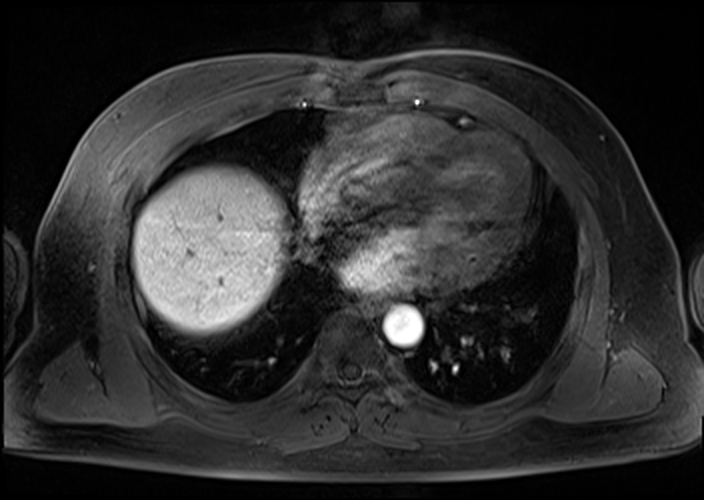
Gadoxetic acid (Gd-EOB-DTPA) enhanced liver MRI, hepatobiliary phase, transverse slice.
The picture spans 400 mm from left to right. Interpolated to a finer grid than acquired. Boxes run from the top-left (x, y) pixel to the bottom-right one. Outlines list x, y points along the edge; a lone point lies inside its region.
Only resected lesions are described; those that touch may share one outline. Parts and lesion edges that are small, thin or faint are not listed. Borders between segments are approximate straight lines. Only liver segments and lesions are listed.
Segment IV is seen at outline 212,172 233,174 257,188 279,210 281,221 276,223 190,179 190,176 196,174. Segment VII: outline 270,278 273,280 271,287 251,307 215,325 184,323 156,303. Segment VIII: outline 184,178 279,224 273,277 165,301 152,299 138,265 136,240 140,220 160,192.
No resected lesion lies on this slice.